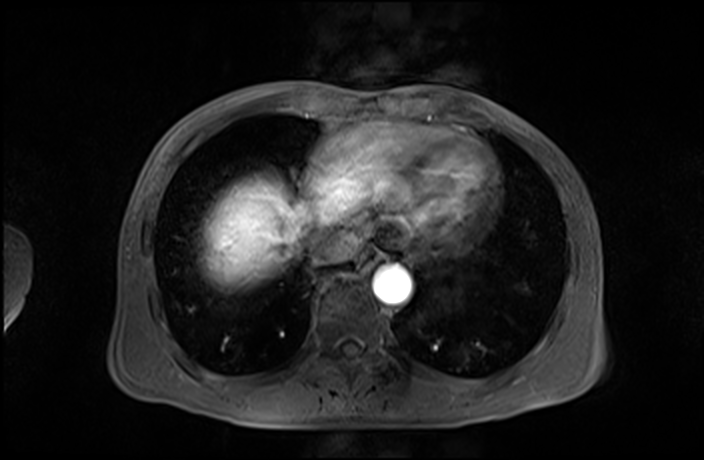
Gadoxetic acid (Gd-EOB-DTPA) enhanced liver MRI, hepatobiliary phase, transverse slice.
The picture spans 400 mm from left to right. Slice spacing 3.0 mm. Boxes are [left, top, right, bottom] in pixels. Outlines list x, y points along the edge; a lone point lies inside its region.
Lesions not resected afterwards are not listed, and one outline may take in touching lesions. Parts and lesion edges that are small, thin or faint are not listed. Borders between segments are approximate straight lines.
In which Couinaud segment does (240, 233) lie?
Segment VIII.
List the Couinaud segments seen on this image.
Segments IV, VII and VIII.